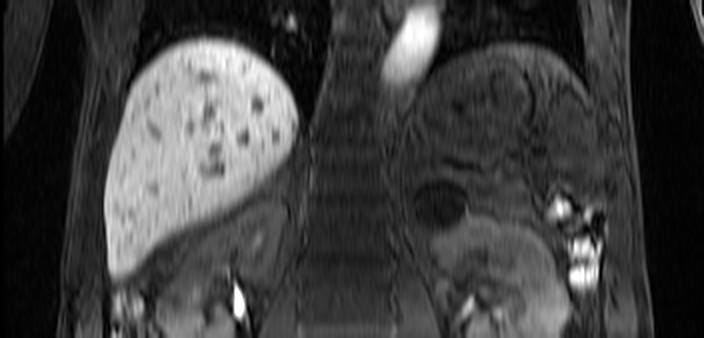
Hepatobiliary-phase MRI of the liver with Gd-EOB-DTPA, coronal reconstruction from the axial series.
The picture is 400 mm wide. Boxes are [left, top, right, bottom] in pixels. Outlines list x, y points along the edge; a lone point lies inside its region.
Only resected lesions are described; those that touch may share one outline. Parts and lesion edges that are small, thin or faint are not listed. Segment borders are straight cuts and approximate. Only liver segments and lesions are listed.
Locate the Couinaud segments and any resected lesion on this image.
Segment 6 occupies outline 107,169 273,169 273,172 265,173 245,194 239,194 236,200 231,200 220,210 213,210 202,221 191,221 180,231 173,231 128,279 111,279 104,199. Segment 7: outline 189,37 226,37 229,42 242,42 271,64 289,91 299,122 287,157 278,168 108,168 114,143 120,141 116,136 118,122 132,80 159,53.
No resected lesion lies on this slice.